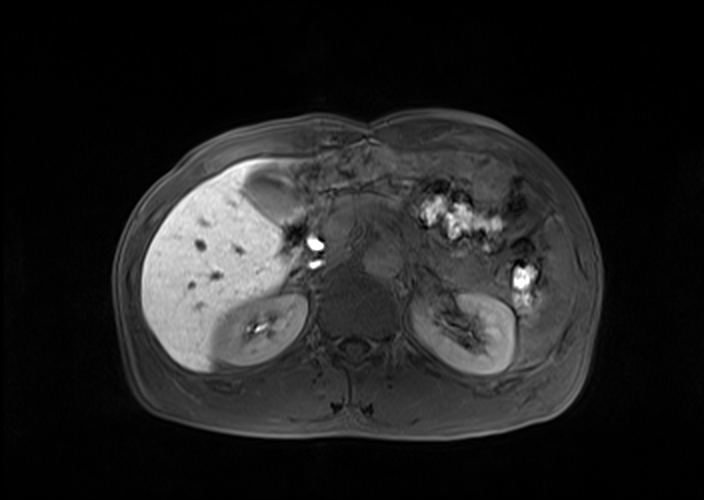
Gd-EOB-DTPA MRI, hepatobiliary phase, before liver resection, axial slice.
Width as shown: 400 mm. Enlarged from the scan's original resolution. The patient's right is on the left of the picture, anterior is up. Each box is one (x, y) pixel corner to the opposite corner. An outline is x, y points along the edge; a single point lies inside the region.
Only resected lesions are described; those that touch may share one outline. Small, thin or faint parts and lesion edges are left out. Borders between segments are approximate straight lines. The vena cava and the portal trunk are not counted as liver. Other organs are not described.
Findings:
- Liver: (142, 158) to (293, 373)
- Spleen: outline 548,218 563,224 567,236 567,257 573,264 571,301 551,349 525,369 510,369 520,353 524,318 535,316 546,303 550,265 550,244 546,239
- Right paraspinal muscle group: (206, 366) to (345, 421)
- Left paraspinal muscle group: (358, 368) to (509, 423)
No resected lesion lies on this slice.